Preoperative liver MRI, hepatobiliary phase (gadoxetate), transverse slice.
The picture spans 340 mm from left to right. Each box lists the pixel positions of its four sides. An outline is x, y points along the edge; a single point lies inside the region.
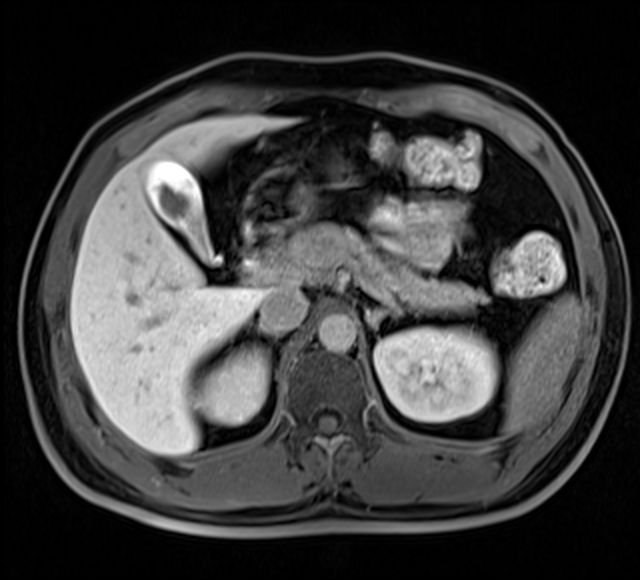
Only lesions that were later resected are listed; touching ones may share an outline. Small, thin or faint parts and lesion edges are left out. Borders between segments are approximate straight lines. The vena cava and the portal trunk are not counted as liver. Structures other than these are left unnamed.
The liver is seen at outline (128, 164) (137, 164) (141, 189) (151, 213) (193, 262) (206, 286) (253, 290) (261, 296) (253, 311) (223, 339) (198, 355) (187, 370) (185, 405) (195, 430) (195, 445) (183, 453) (158, 453) (126, 435) (96, 399) (74, 345) (72, 284) (84, 230) (100, 194) and outline (240, 116) (287, 118) (291, 123) (264, 129) (249, 137) (232, 139) (199, 163) (186, 163) (171, 155) (146, 157) (148, 150) (158, 140) (182, 126) (200, 120). The spleen is seen at outline (564, 298) (571, 298) (579, 310) (575, 351) (559, 387) (543, 409) (525, 427) (510, 431) (506, 420) (508, 400) (512, 399) (514, 364) (518, 363) (522, 346) (526, 345) (540, 318). The right paraspinal musculature lies at (266, 479). The left paraspinal musculature lies at outline (382, 446) (391, 446) (432, 462) (495, 462) (497, 477) (483, 491) (467, 497) (433, 501) (370, 501) (352, 489) (349, 479) (338, 479) (340, 456) (348, 448) (353, 448) (367, 460).